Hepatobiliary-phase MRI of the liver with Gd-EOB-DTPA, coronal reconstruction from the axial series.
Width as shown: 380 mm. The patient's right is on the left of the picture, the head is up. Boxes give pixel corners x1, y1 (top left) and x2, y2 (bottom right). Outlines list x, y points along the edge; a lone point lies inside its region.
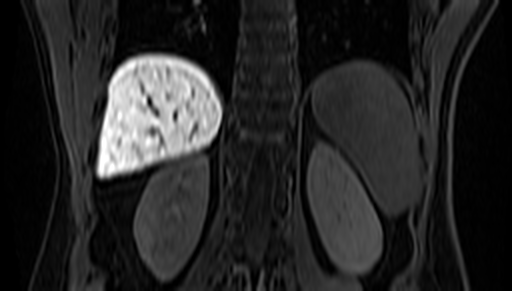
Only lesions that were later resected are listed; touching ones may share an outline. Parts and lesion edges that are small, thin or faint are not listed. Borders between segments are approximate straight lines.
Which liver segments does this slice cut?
Segments 6 and 7.
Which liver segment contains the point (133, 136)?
Segment 6.
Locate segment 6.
x1=98 y1=105 x2=221 y2=177.
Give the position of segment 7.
x1=108 y1=57 x2=217 y2=104.
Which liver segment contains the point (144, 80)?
Segment 7.